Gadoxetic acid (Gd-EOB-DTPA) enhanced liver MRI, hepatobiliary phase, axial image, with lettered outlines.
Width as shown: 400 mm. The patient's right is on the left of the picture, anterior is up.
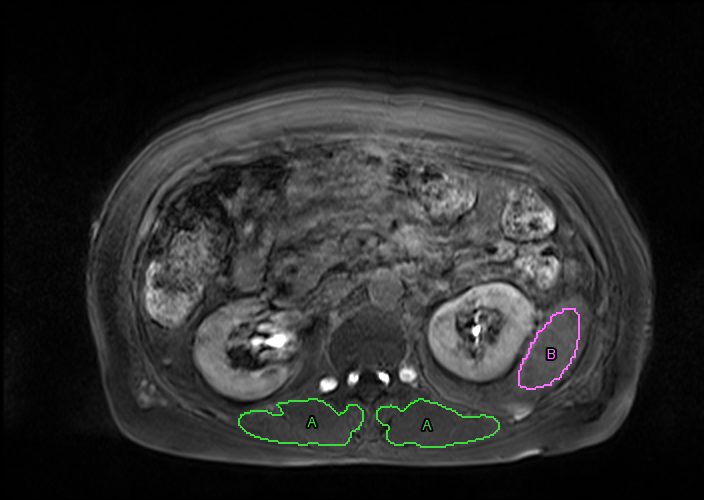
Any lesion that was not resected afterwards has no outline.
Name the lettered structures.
A: paraspinal musculature
B: spleen